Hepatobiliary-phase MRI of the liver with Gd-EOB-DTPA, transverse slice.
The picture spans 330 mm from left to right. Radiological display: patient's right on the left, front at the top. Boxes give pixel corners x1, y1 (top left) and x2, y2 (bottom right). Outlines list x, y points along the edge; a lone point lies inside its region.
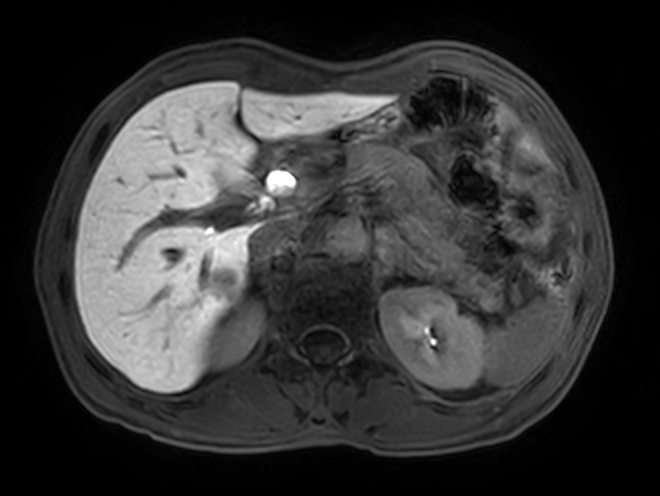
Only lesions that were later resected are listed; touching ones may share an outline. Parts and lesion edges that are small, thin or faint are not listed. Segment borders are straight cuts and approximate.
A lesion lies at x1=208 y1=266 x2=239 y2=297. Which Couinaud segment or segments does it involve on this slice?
Segment VI.
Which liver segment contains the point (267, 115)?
Segment III.
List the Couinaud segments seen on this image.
Segments III, IV, V and VI.